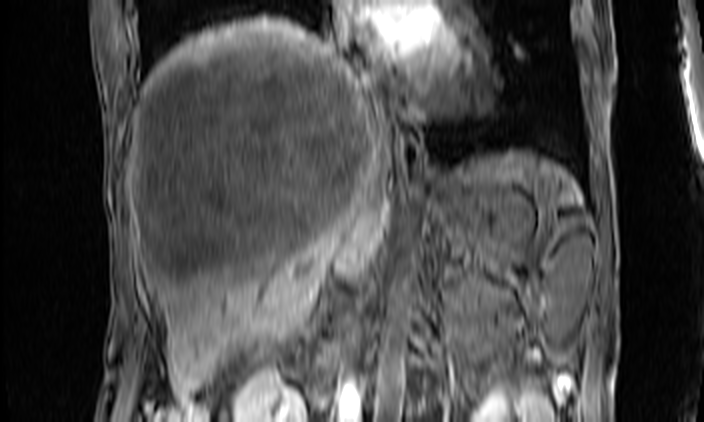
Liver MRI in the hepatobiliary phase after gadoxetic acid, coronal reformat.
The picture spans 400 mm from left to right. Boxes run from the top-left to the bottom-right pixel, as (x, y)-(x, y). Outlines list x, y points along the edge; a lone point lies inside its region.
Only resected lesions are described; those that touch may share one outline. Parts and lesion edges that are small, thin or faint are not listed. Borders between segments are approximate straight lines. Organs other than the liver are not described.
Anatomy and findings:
- Segment 1: outline (379, 206) (389, 207) (391, 230) (383, 238) (375, 262) (367, 272) (360, 279) (343, 279) (336, 272) (334, 259) (350, 235) (352, 222) (358, 220) (360, 211) (376, 211)
- Segment 2: (501, 171)
- Segment 4: outline (365, 116) (370, 116) (375, 122) (373, 130) (379, 143) (375, 154) (375, 162) (371, 169) (372, 178) (370, 172) (372, 154) (368, 146)
- Segment 5: outline (147, 274) (327, 274) (327, 278) (321, 280) (317, 304) (304, 331) (295, 331) (278, 347) (237, 352) (213, 370) (203, 388) (191, 397) (190, 405) (179, 405) (168, 373) (166, 307)
- Segment 8: outline (241, 16) (298, 21) (359, 85) (371, 154) (371, 178) (361, 180) (367, 188) (351, 196) (359, 214) (327, 273) (145, 274) (130, 246) (126, 183) (142, 85) (152, 64) (191, 32)
- Focal liver lesion: (134, 26)-(375, 305); lying in segment 8; 175 mm across on this slice; hypointense relative to the liver